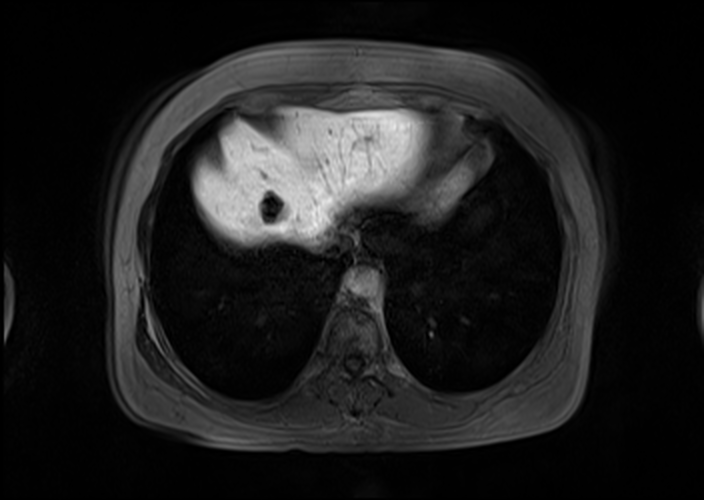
Hepatobiliary-phase MRI of the liver with Gd-EOB-DTPA, transverse slice.
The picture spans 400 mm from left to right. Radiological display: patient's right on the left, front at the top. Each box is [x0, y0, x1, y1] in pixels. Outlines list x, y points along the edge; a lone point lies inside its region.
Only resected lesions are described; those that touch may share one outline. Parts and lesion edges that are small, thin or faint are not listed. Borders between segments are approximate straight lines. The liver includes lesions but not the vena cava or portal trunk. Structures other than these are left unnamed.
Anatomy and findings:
- Liver: outline 298,110 317,110 324,114 363,114 378,110 413,112 425,120 423,161 411,183 403,189 370,191 346,199 323,222 319,237 315,239 272,233 261,239 240,241 218,233 196,197 194,182 198,170 216,155 224,130 245,124 272,138 281,138 284,118
No resected lesion lies on this slice.